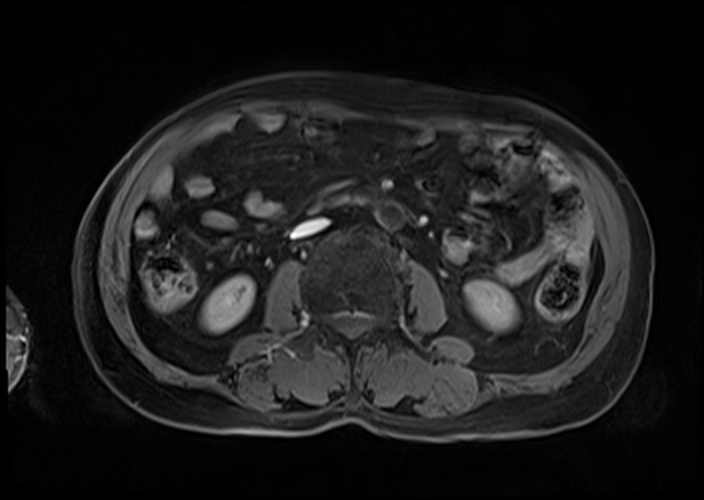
Hepatobiliary-phase MRI of the liver with Gd-EOB-DTPA, axial image.
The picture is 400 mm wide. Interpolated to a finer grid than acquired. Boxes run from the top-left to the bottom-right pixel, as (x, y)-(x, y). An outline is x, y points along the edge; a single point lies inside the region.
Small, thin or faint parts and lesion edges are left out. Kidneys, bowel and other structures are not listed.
Right paraspinal muscle group (erector spinae): (238, 350)-(345, 407). The left paraspinal muscle group (erector spinae) lies at (364, 352)-(479, 415).